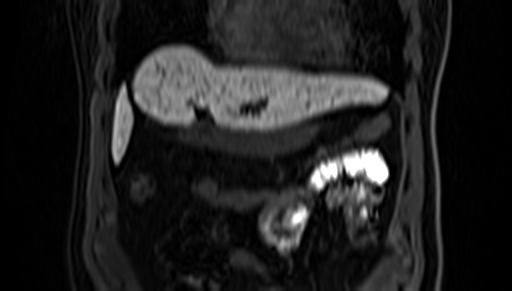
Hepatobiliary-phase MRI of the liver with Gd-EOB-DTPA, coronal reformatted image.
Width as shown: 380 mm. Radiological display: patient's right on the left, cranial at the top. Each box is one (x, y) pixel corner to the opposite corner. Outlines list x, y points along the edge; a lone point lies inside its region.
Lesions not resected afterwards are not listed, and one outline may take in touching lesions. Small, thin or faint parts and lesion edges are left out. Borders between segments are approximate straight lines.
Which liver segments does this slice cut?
Segments II, III, IV and V.
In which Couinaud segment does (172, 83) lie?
Segment IV.
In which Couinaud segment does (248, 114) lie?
Segment III.
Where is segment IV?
Outline 171,44 184,44 187,49 195,49 217,69 235,69 231,87 212,104 195,108 189,124 164,124 145,112 134,95 134,77 142,61 156,49 168,49.
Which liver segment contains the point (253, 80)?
Segment II.